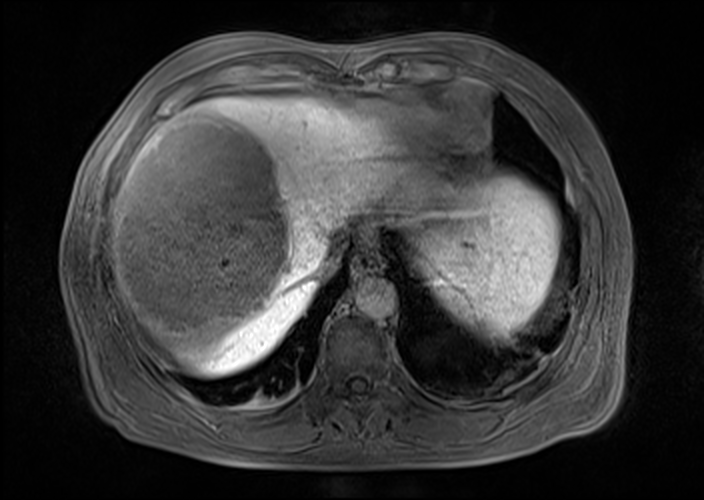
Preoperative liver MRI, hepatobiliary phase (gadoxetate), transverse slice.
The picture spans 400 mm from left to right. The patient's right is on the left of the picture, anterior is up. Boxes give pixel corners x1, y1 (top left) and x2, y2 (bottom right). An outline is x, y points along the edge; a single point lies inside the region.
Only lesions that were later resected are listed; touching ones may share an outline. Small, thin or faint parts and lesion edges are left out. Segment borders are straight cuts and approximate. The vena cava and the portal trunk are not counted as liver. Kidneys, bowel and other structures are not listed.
The liver lies at outline 212,98 309,100 371,120 385,132 392,162 438,186 461,190 513,178 539,188 557,216 557,253 543,301 507,331 472,327 436,299 422,275 424,216 378,197 325,230 327,257 309,301 261,357 225,375 190,373 122,297 112,224 118,190 144,142 178,112. The liver lesion is seen at outline 190,112 231,120 261,138 279,166 279,191 293,218 293,257 287,271 273,284 265,305 213,345 176,337 142,315 118,275 114,253 114,238 130,205 138,162 174,118, in segment VIII, 133 mm across on this slice, darker than the surrounding parenchyma.